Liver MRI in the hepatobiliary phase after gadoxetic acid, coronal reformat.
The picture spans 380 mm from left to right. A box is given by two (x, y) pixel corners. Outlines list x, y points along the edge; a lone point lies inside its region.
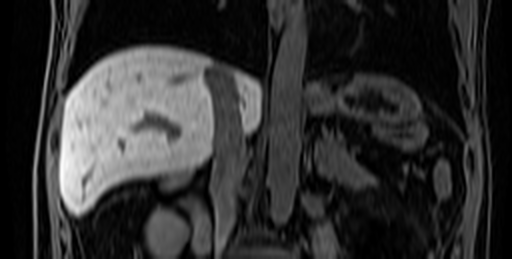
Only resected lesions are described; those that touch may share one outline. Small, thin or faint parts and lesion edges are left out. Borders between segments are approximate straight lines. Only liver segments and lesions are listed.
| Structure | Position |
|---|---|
| segment I | (236, 73)-(261, 133) |
| segment V | (60, 121)-(213, 213) |
| segment VIII | (64, 45)-(213, 121) |